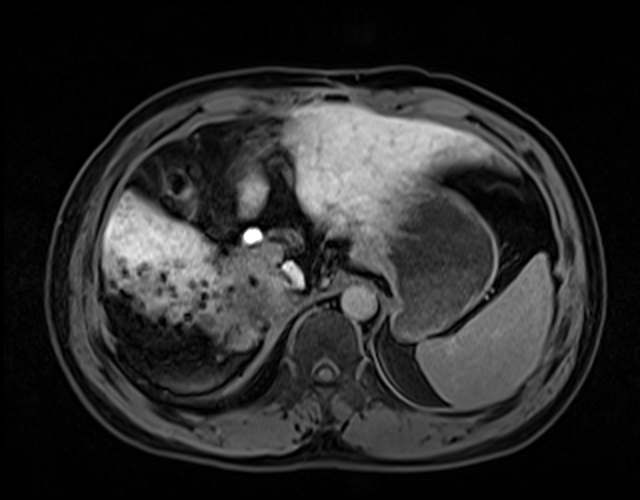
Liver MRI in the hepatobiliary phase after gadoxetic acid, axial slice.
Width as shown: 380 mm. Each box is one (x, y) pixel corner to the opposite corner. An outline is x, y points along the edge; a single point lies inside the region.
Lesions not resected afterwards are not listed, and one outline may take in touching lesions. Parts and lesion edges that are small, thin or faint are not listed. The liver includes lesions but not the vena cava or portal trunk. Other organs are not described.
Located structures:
- Liver: outline 126,196 195,230 209,250 212,266 220,256 234,254 273,258 280,270 286,262 293,262 303,272 301,287 289,280 297,303 281,319 266,321 249,351 226,351 195,319 170,317 161,307 148,309 135,291 112,277 104,261 108,224 and box (242, 176) to (265, 213) and box (282, 104) to (489, 233)
- Spleen: outline 536,256 541,256 549,268 549,315 533,365 499,399 471,405 450,403 428,375 420,348 465,332 472,320 483,316 516,283
- Focal liver lesion: (192, 254) to (297, 351); 64 mm across on this slice; hypointense to the surrounding liver